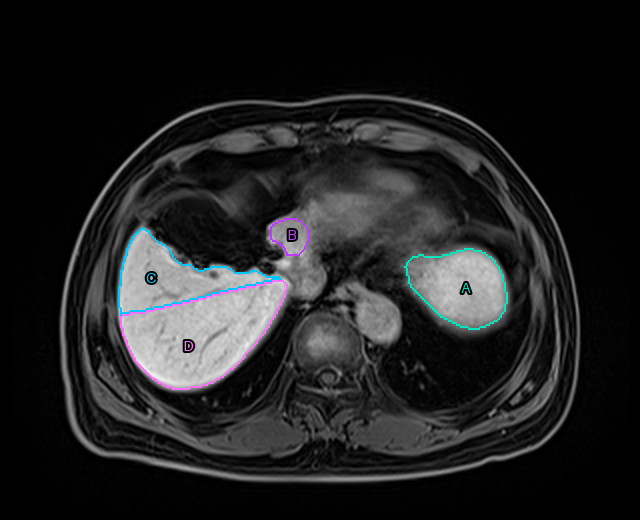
Gadoxetic acid (Gd-EOB-DTPA) enhanced liver MRI, hepatobiliary phase, axial image, with regions outlined and lettered.
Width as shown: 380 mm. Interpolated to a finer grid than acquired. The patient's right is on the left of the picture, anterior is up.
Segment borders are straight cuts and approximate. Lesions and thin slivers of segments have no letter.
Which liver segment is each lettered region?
A: Couinaud segment II
B: Couinaud segment IV
C: Couinaud segment VIII
D: Couinaud segment VII